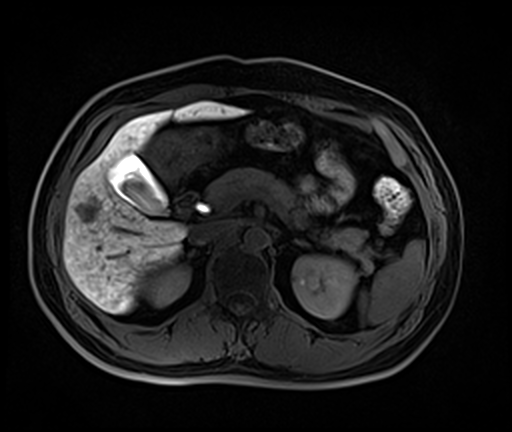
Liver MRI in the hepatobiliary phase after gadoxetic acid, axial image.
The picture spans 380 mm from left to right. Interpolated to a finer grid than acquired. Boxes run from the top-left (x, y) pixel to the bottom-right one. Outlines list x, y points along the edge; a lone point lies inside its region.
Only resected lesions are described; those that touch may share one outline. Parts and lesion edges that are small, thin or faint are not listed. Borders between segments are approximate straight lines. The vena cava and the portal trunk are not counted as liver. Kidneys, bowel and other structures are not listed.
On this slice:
- Liver: outline 154,114 165,114 165,117 153,124 139,147 108,155 103,160 103,177 114,196 152,222 181,226 183,237 179,240 179,249 171,257 152,263 139,274 129,307 119,313 110,313 88,299 66,269 64,238 68,200 78,176 104,155 112,138 124,126 and box (174, 102) to (245, 119)
- Spleen: outline 418,240 425,242 425,253 421,277 413,293 407,303 393,315 379,323 370,323 362,309 362,298 372,293 376,274 384,268 389,268 402,257 412,242
- Liver lesion: (74, 194) to (101, 223); in segment V; measuring 23 mm on this slice; hypointense relative to the liver